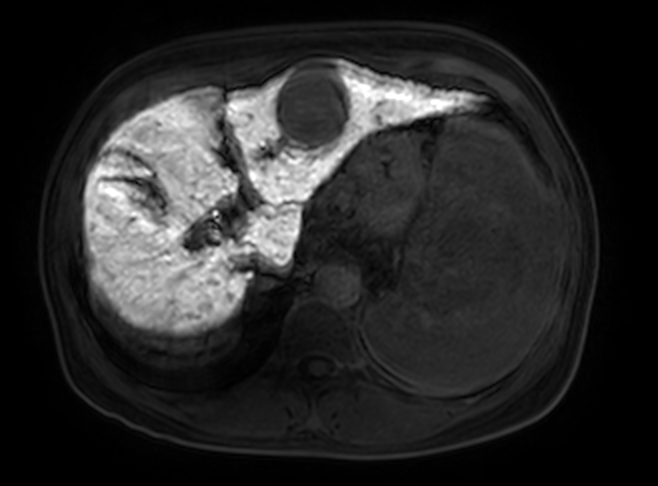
Liver MRI in the hepatobiliary phase after gadoxetic acid, axial slice.
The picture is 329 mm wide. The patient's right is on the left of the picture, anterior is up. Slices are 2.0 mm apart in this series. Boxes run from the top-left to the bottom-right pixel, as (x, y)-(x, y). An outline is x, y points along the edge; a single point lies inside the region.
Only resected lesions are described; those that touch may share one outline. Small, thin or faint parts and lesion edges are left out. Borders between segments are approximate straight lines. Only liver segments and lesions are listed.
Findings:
- Segment I: outline (266, 204) (278, 208) (295, 204) (301, 210) (301, 235) (293, 259) (285, 265) (276, 265) (253, 251) (242, 255) (236, 243) (250, 227) (248, 214)
- Segment III: outline (312, 58) (343, 60) (388, 78) (469, 92) (479, 96) (487, 107) (436, 113) (381, 133) (368, 131) (305, 199) (295, 203) (268, 201) (246, 177) (226, 100) (234, 88) (271, 82) (280, 72)
- Segment IV: outline (206, 88) (225, 90) (213, 147) (219, 163) (239, 178) (237, 191) (226, 193) (213, 203) (119, 135) (112, 137) (148, 104) (180, 92)
- Segment V: outline (90, 174) (102, 186) (125, 192) (139, 202) (176, 248) (203, 254) (235, 242) (239, 253) (92, 279) (82, 243) (82, 206) and outline (114, 136) (131, 144) (211, 202) (197, 225) (181, 231) (166, 229) (166, 198) (160, 182) (139, 157) (123, 151) (106, 153) (108, 142)
- Segment VI: outline (232, 254) (243, 256) (239, 259) (247, 276) (245, 295) (223, 323) (203, 331) (154, 331) (140, 327) (120, 315) (94, 283) (96, 278)
- Focal liver lesion: outline (308, 62) (329, 62) (335, 66) (345, 84) (347, 117) (339, 135) (329, 143) (317, 149) (298, 149) (280, 131) (278, 100) (286, 76); located in segment III; longest diameter 46 mm here; darker than the surrounding parenchyma